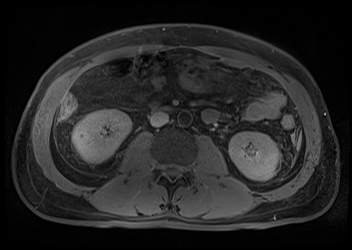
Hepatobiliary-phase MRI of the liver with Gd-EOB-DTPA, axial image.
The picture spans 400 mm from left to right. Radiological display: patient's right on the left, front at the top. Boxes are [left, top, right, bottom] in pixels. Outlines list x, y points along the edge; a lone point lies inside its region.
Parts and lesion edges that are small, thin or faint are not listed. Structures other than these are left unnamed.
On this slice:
- Right paraspinal musculature: outline 135,173 142,173 147,180 149,187 158,186 166,189 167,204 160,206 160,212 151,215 138,212 135,215 131,215 109,211 97,205 94,197 98,192 109,190 111,188 127,183
- Left paraspinal musculature: outline 201,177 220,179 247,192 253,199 251,205 239,213 216,218 206,218 203,215 189,217 182,214 179,206 175,206 173,202 174,195 180,187 187,189 190,186 194,185 195,181